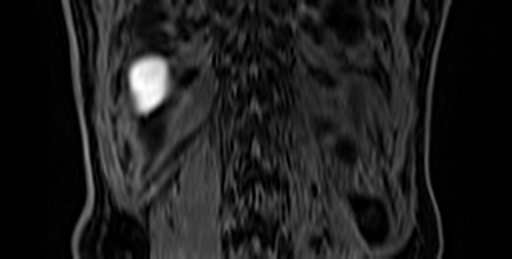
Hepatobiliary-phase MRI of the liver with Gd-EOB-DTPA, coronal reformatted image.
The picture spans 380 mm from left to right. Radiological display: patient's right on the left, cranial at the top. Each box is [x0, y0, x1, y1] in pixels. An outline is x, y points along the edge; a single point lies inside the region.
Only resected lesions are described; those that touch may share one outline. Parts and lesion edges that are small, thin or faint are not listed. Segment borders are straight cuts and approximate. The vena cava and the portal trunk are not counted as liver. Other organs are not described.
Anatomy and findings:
- Liver: [132, 57, 165, 108]
No lesion that was later resected is cut by this slice.